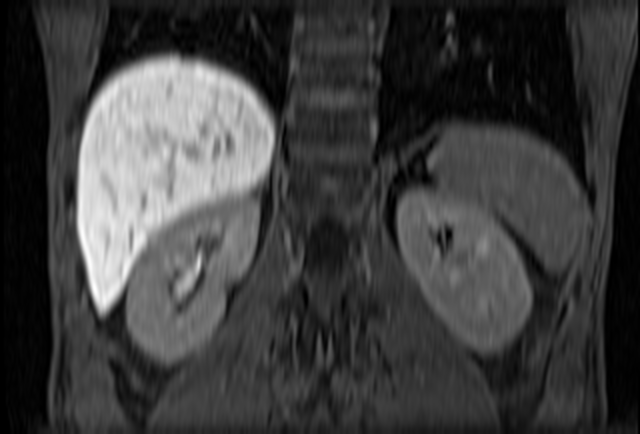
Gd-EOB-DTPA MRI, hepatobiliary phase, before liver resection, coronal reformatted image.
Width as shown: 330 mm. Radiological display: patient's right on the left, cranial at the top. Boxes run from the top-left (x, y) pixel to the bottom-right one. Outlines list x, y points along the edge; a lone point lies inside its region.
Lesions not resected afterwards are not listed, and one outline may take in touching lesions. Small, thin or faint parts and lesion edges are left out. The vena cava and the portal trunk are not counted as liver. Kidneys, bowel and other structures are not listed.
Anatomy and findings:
- Liver: (74, 47) to (273, 318)
- Spleen: (430, 122) to (581, 263)
- Hepatic lesion: (176, 47) to (195, 67); 13 mm across on this slice; hypointense to the surrounding liver